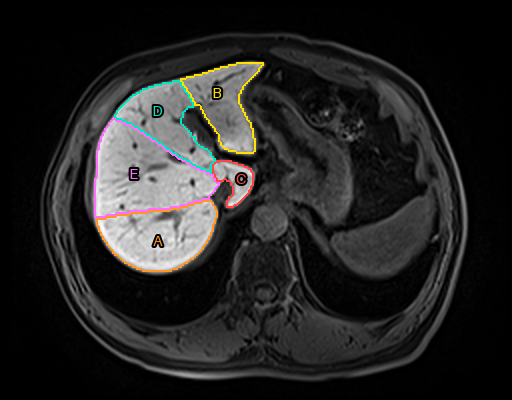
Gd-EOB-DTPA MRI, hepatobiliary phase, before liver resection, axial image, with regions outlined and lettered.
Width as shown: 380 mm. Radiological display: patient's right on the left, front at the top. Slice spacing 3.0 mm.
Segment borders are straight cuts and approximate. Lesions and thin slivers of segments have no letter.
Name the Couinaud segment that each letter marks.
A: segment VII (right posterior section, superior)
B: segment III (left lateral section, inferior)
C: segment I (caudate lobe)
D: segment IV (left medial section)
E: segment VIII (right anterior section, superior)